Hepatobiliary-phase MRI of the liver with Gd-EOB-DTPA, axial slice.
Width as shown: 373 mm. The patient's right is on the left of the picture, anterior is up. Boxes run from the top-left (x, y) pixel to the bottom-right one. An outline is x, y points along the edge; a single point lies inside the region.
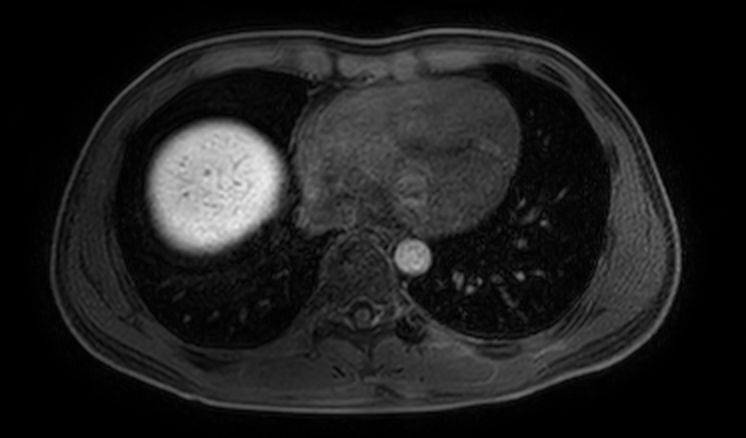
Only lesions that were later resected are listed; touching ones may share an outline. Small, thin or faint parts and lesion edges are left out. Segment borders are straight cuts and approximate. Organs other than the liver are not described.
Segment 4 lies at (236, 139). Segment 8 lies at (201, 202).
This slice passes through no resected lesion.